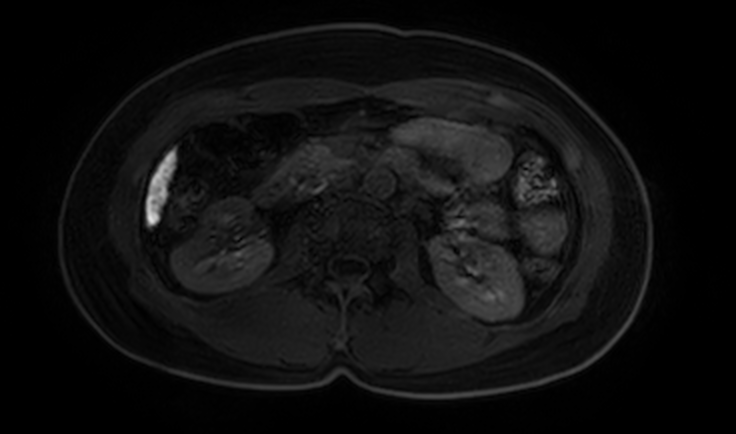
Liver MRI in the hepatobiliary phase after gadoxetic acid, transverse slice.
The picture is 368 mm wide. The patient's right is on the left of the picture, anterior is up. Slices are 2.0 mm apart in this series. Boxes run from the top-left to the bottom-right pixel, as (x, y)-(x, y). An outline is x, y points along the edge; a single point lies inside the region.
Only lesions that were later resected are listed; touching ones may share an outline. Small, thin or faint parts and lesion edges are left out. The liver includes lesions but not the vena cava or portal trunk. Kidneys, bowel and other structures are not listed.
The liver lies at outline (176, 146) (177, 167) (171, 178) (171, 185) (169, 186) (169, 193) (167, 194) (167, 205) (163, 208) (159, 216) (159, 223) (150, 227) (148, 216) (146, 215) (146, 196) (148, 195) (148, 188) (152, 183) (154, 172) (160, 165) (160, 160). Right paraspinal muscle group (erector spinae): (208, 286)-(339, 361). The left paraspinal muscle group (erector spinae) occupies (354, 298)-(485, 369).